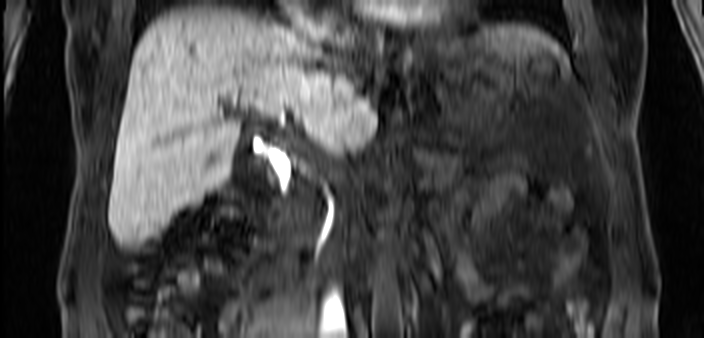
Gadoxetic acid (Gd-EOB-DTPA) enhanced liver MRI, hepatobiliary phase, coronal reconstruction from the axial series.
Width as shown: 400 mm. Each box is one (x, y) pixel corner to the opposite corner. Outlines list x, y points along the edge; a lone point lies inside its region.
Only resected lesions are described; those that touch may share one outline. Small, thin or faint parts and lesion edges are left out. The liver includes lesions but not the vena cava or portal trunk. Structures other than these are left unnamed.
The liver occupies outline 188,0 223,0 251,11 259,21 282,26 315,54 313,69 330,78 345,75 375,112 377,125 364,147 336,157 308,135 296,110 282,115 245,110 229,178 200,200 181,205 150,237 119,242 110,225 110,196 134,54 152,22.
No lesion that was later resected is cut by this slice.